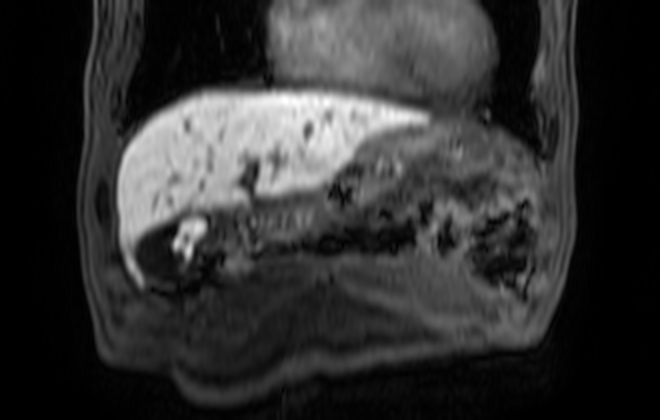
Liver MRI in the hepatobiliary phase after gadoxetic acid, coronal reformatted image.
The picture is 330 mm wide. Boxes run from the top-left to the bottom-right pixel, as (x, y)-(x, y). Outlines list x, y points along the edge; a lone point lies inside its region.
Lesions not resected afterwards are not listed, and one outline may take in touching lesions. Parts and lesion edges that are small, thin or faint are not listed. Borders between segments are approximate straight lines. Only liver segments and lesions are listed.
Segment II (left lateral section, superior) occupies outline (250, 92) (362, 92) (377, 100) (392, 100) (405, 108) (416, 108) (427, 118) (412, 127) (377, 131) (354, 147) (256, 147) (254, 109) (248, 102). Segment III (left lateral section, inferior) lies at outline (256, 148) (353, 148) (353, 150) (349, 158) (316, 187) (295, 187) (292, 191) (281, 191) (278, 195) (259, 195) (256, 185) (260, 178) (260, 161). Segment IV (left medial section) lies at outline (201, 92) (249, 92) (247, 102) (253, 109) (257, 159) (251, 159) (239, 177) (245, 198) (220, 207) (185, 207) (156, 223) (138, 174) (138, 165) (144, 158) (146, 125) (167, 108). Segment V (right anterior section, inferior) lies at outline (120, 180) (139, 180) (145, 189) (155, 221) (152, 227) (147, 227) (137, 237) (128, 251) (120, 242) (120, 213) (118, 210). Segment VIII (right anterior section, superior) occupies outline (143, 128) (147, 130) (143, 141) (143, 158) (137, 165) (139, 179) (120, 179) (120, 169) (124, 153) (130, 146) (134, 137).
This slice passes through no resected lesion.